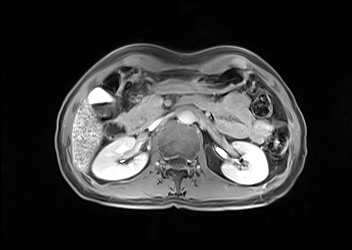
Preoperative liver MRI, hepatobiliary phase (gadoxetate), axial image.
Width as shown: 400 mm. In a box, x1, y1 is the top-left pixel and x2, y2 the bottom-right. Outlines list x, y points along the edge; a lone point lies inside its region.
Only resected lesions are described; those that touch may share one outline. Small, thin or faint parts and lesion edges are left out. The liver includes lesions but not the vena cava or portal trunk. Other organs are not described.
{"liver": "x1=72 y1=100 x2=98 y2=170", "right back muscle group (paraspinal)": "x1=106 y1=175 x2=173 y2=197", "left back muscle group (paraspinal)": "x1=181 y1=177 x2=251 y2=199"}